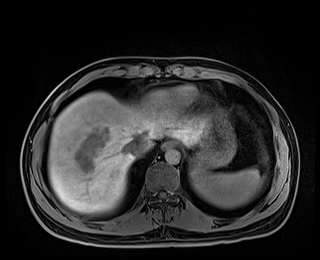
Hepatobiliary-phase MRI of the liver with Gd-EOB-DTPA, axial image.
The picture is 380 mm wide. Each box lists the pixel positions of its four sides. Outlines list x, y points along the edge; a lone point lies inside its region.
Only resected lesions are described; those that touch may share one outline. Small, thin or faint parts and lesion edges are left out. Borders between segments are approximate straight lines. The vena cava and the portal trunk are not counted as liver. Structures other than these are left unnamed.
Liver: outline (92, 92) (106, 93) (128, 106) (145, 107) (156, 103) (179, 118) (201, 117) (207, 122) (199, 139) (192, 144) (166, 134) (157, 138) (148, 138) (142, 133) (134, 135) (125, 144) (134, 158) (126, 170) (119, 201) (107, 210) (84, 212) (67, 205) (54, 189) (49, 153) (59, 115). The spleen is seen at outline (251, 167) (254, 167) (259, 172) (260, 179) (258, 188) (247, 200) (239, 204) (224, 205) (211, 201) (199, 193) (192, 179) (193, 171) (195, 171) (197, 175) (208, 178) (209, 176) (215, 174) (236, 174). The liver lesion occupies outline (98, 126) (102, 129) (106, 126) (109, 127) (112, 139) (106, 144) (100, 156) (93, 159) (95, 164) (94, 171) (89, 174) (84, 174) (76, 164) (74, 154) (75, 151) (79, 148) (81, 142) (86, 137) (85, 133), in Couinaud segment VIII with extension into Couinaud segment VII, measuring 64 mm on this slice, hypointense to the surrounding liver.